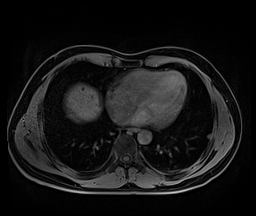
Gadoxetic acid (Gd-EOB-DTPA) enhanced liver MRI, hepatobiliary phase: 9 axial slices through the liver, ordered from head to feet.
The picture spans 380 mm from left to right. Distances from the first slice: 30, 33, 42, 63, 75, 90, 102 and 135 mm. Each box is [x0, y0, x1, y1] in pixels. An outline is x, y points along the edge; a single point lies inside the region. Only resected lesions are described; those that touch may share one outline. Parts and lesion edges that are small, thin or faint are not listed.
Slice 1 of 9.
Cuts the liver.
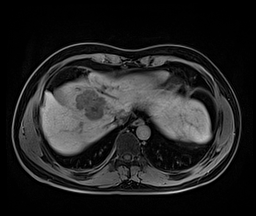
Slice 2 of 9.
Cuts the liver. Hepatic lesion 1 at [75, 90, 105, 119], longest diameter 51 mm here, hypointense relative to the liver.
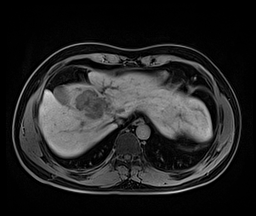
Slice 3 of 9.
Cuts the liver. Hepatic lesion 1 at [75, 90, 105, 119], longest diameter 48 mm here, hypointense to the surrounding liver.
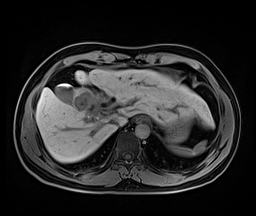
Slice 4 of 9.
Cuts the liver. Hepatic lesion 1 at [74, 90, 100, 115], 42 mm across on this slice.
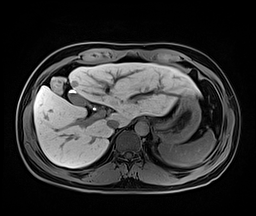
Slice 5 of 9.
Cuts the liver. Hepatic lesion 2 at [71, 80, 78, 87], 12 mm across on this slice.
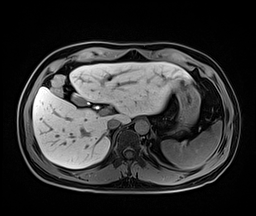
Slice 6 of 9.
Cuts the liver.
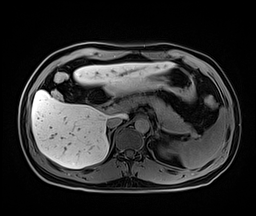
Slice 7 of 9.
Cuts the liver.
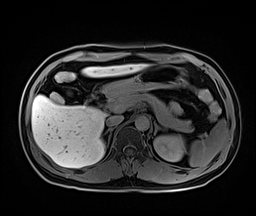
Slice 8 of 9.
Cuts the liver.
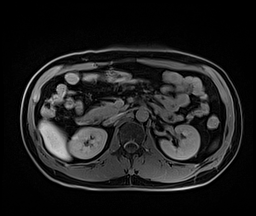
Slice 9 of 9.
Cuts the liver.
Summary: hepatic lesion 1, up to 51 mm across; hepatic lesion 2, up to 12 mm across; later resected.